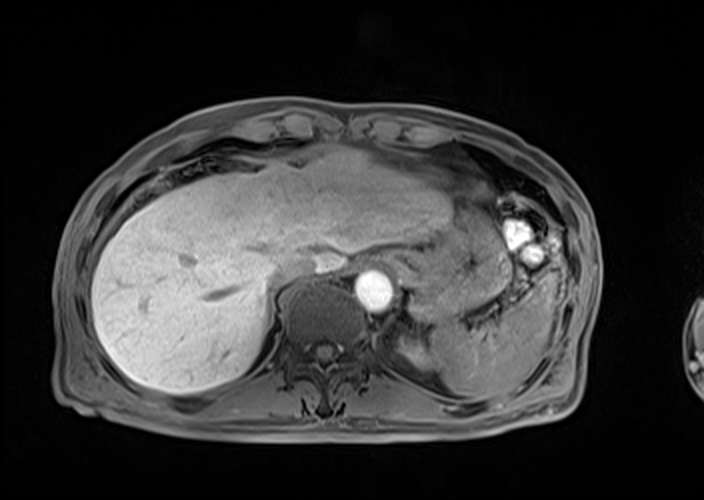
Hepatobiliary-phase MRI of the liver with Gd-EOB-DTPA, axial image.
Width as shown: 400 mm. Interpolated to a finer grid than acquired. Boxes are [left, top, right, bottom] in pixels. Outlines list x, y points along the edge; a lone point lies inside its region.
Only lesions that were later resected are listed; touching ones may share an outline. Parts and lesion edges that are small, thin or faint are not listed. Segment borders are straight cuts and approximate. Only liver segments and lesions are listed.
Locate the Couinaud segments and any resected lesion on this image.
Couinaud segment I: outline 324,250 343,254 347,261 339,269 334,269 329,273 316,273 316,262 310,257 310,254 312,252 323,252. Couinaud segment II: outline 340,150 359,152 370,164 399,172 417,180 426,190 447,198 447,227 409,241 382,241 355,253 330,247 329,243 318,243 308,166. Couinaud segment IV lies at outline 276,166 309,170 317,243 302,245 291,253 280,253 279,249 138,213 162,196 202,178 216,174 259,174. Couinaud segment VII: outline 268,276 267,317 261,341 243,373 219,385 187,393 158,391 128,377 100,341 102,336. Couinaud segment VIII: outline 136,212 246,244 279,250 287,257 267,277 98,337 92,319 96,268 108,242.